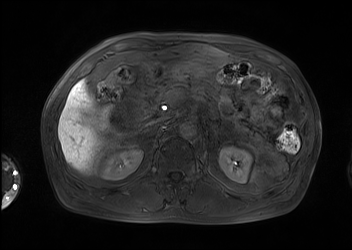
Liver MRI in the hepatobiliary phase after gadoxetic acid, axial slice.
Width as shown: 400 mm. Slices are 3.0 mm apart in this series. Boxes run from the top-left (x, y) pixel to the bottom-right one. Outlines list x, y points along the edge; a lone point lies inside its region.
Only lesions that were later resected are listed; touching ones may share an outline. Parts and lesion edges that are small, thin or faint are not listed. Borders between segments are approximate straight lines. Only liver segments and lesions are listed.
Findings:
- S5: (58, 82) to (142, 136)
- S6: (59, 137) to (103, 171)
- Lesion: (109, 103) to (140, 134); located in S5; measuring 39 mm on this slice; hypointense relative to the liver